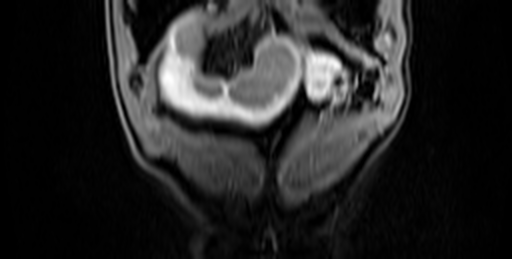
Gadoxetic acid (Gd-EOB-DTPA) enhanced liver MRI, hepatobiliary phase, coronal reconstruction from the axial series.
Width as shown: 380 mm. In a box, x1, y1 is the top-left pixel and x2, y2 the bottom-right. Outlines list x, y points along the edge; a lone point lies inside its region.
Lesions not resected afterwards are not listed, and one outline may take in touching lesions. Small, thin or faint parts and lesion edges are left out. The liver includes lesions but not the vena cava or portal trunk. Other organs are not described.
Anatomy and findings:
- Liver: outline 191,12 197,17 201,33 199,47 203,49 195,72 222,77 223,85 234,83 232,78 236,69 245,72 254,67 254,49 271,36 288,40 297,49 301,57 297,83 289,99 269,120 240,120 238,116 188,112 168,95 162,79 166,57 176,47 176,25 and outline 308,53 315,53 317,57 331,57 335,61 329,83 325,91 318,96 311,96 306,87 304,65
- Focal liver lesion: outline 191,20 197,21 197,23 195,23 193,27 198,28 201,33 199,37 199,47 201,51 200,52 177,52 176,45 174,43 176,39 176,33 174,29 177,24 189,24 and box x1=192 y1=40 x2=297 y2=112; longest diameter 81 mm here (largest piece); hypointense relative to the liver